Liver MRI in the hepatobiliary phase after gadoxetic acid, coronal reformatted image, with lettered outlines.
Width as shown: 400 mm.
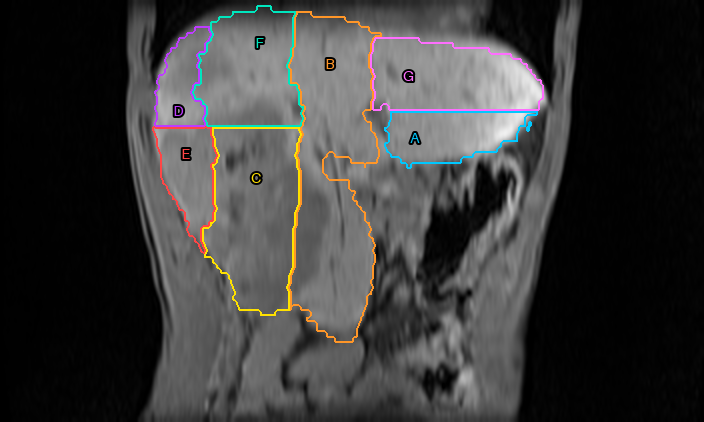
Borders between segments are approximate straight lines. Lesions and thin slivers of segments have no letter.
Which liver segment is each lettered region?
A: segment III (left lateral section, inferior)
B: segment IV (left medial section)
C: segment V (right anterior section, inferior)
D: segment VII (right posterior section, superior)
E: segment VI (right posterior section, inferior)
F: segment VIII (right anterior section, superior)
G: segment II (left lateral section, superior)